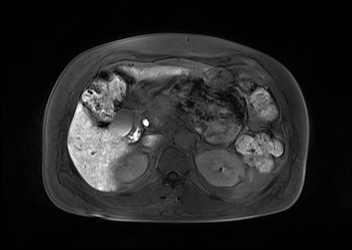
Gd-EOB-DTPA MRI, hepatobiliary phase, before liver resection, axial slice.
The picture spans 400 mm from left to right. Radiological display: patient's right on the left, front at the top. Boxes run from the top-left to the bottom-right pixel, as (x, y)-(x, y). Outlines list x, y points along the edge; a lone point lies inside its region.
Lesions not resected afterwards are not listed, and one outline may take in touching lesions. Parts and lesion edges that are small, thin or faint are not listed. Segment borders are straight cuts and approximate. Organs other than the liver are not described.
Segment III: (122, 66)-(189, 79). Segment V occupies outline (78, 102) (81, 103) (82, 108) (85, 110) (95, 126) (108, 129) (120, 141) (126, 144) (126, 148) (70, 156) (67, 146) (68, 130). Segment VI: (71, 149)-(127, 191).
No lesion that was later resected is cut by this slice.